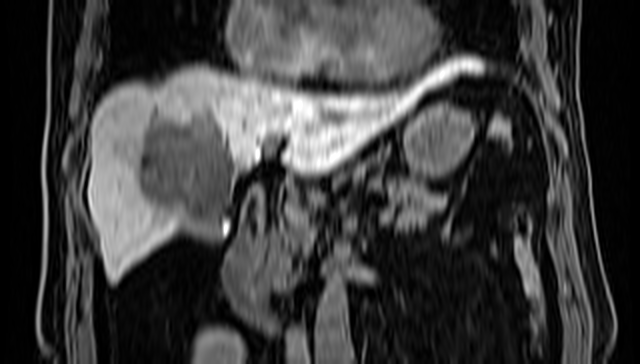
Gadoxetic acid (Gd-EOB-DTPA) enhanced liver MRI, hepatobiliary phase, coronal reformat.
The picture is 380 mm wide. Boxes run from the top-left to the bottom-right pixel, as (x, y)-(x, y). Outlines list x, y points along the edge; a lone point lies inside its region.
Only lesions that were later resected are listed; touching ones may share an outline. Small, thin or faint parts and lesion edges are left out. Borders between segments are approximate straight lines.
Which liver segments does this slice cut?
Segments 2, 3, 4, 5 and 8.
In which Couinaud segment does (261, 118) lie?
Segment 4.
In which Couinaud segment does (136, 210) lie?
Segment 5.
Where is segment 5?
Outline (90, 167) (231, 167) (231, 180) (235, 182) (231, 198) (233, 205) (227, 206) (219, 216) (184, 216) (181, 211) (177, 223) (179, 231) (175, 236) (150, 257) (135, 262) (121, 281) (111, 287) (106, 281) (100, 238) (88, 200).
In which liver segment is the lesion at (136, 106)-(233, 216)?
Segments 5 and 8.
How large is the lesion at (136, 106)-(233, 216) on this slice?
About 73 mm.
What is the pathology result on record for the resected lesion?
Hepatocellular carcinoma.